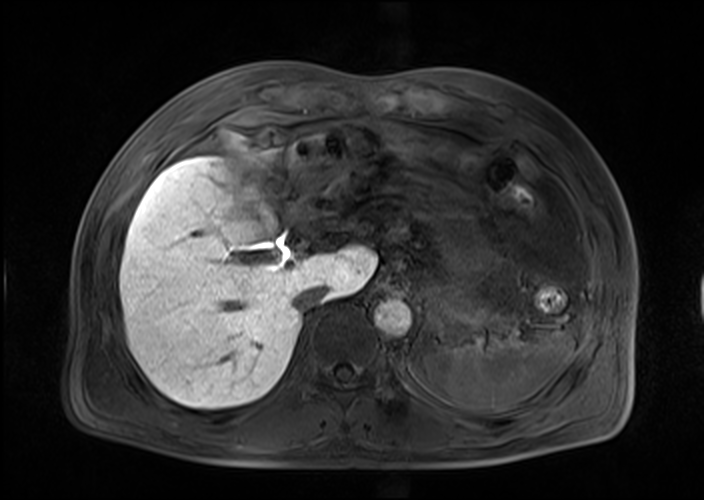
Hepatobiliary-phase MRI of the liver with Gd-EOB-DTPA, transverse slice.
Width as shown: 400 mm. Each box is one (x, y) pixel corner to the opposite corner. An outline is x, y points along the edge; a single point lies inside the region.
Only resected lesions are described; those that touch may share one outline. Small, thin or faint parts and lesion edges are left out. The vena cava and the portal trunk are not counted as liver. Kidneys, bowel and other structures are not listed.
Liver: (120, 158) to (377, 407). The spleen lies at (440, 338) to (569, 405).
No resected lesion lies on this slice.